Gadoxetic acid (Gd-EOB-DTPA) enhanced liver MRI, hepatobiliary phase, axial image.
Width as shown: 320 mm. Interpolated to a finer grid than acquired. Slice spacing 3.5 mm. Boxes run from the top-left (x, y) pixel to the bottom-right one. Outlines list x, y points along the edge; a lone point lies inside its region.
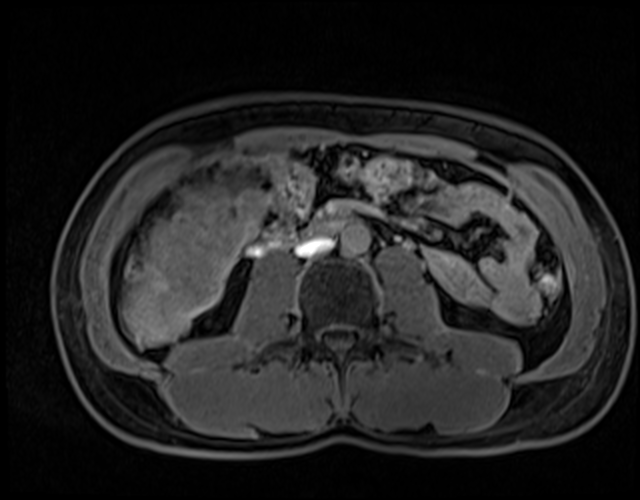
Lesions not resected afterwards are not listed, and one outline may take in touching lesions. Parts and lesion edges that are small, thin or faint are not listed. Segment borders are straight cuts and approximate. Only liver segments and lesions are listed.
On this slice:
- Segment V: (124, 172) to (273, 285)
- Segment VI: (120, 280) to (223, 345)
- Focal liver lesion: (120, 172) to (273, 345); in segment V with extension into segment VI; measuring 104 mm on this slice